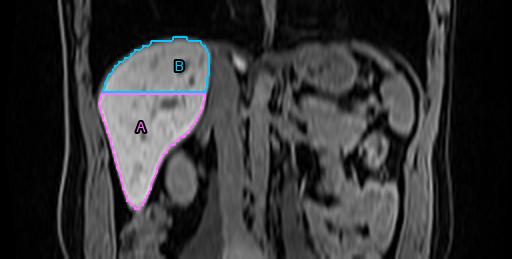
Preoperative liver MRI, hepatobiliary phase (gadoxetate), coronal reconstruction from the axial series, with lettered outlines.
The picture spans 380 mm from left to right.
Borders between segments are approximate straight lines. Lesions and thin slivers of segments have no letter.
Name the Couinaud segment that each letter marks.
A: S6
B: S7